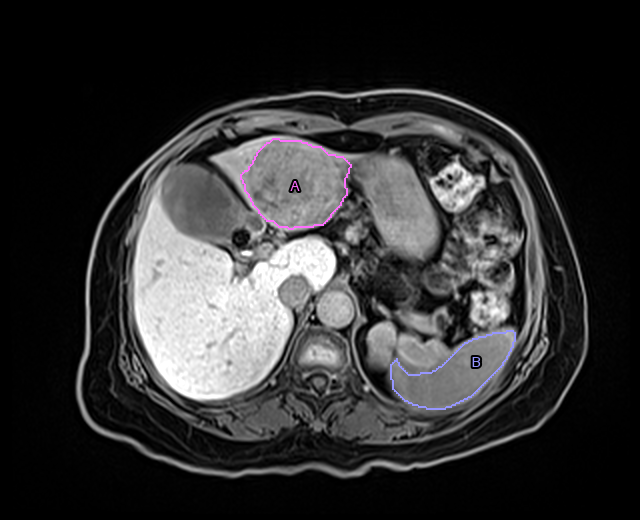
Preoperative liver MRI, hepatobiliary phase (gadoxetate), axial image, with lettered outlines.
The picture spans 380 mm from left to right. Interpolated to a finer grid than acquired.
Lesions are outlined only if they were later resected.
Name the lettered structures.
A: hepatic lesion (later resected)
B: spleen